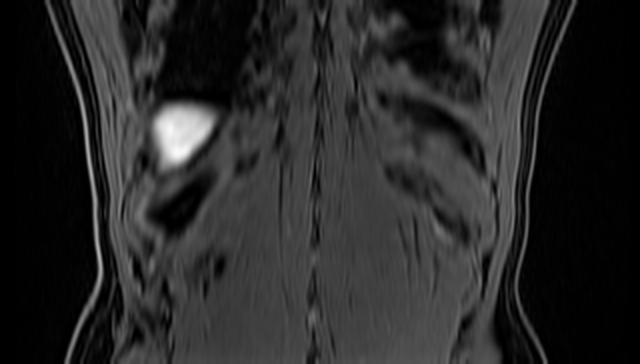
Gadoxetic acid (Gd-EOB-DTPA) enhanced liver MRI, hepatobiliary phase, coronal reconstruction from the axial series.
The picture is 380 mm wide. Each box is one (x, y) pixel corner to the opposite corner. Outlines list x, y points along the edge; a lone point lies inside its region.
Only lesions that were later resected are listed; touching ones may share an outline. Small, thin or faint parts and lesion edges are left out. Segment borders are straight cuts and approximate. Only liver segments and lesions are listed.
Segment VI: (176, 144). Segment VII lies at (192, 114).